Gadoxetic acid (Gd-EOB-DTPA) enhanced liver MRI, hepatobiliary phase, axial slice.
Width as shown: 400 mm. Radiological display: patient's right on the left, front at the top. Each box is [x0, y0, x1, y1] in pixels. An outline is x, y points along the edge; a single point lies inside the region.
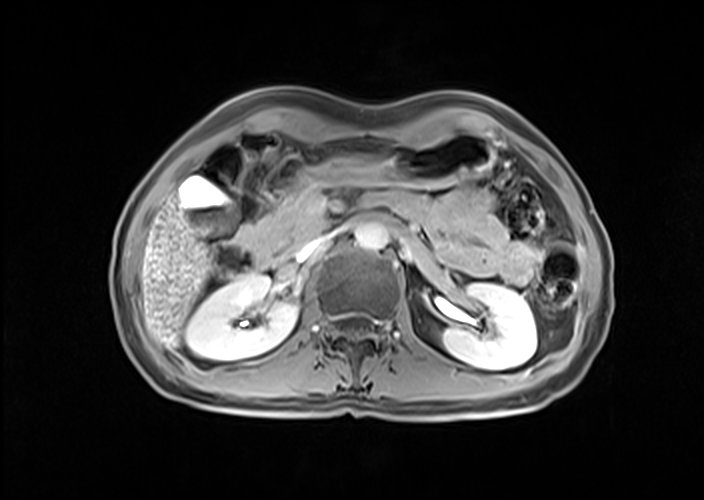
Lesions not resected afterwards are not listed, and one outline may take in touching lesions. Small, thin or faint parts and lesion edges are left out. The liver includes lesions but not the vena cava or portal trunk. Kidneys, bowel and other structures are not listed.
The liver is seen at outline 166,202 203,240 207,258 203,291 197,294 179,328 177,345 164,345 156,339 150,333 144,315 144,250 150,228. The right back muscle group (paraspinal) lies at outline 302,352 313,352 318,358 337,360 347,366 351,387 338,385 333,395 260,395 224,387 216,383 214,377 220,372 257,370 272,362 295,358. The left back muscle group (paraspinal) lies at outline 394,358 431,362 454,372 495,378 497,387 487,393 465,397 372,397 372,390 364,389 358,381 364,360.